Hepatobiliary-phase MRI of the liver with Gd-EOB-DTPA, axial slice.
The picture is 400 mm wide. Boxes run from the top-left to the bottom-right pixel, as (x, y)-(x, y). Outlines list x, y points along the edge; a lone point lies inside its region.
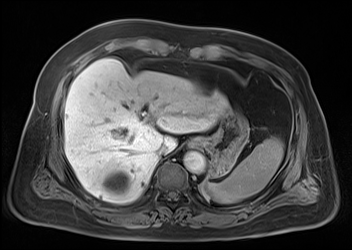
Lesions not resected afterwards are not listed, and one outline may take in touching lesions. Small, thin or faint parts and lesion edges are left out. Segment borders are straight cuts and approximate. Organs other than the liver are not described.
S1 is seen at (171, 143). S2 lies at (182, 106). S4 lies at (106, 81). S7 lies at (118, 178). S8: (90, 129). The lesion lies at (200, 81)-(214, 95), located in S2, measuring 18 mm on this slice, hypointense relative to the liver.